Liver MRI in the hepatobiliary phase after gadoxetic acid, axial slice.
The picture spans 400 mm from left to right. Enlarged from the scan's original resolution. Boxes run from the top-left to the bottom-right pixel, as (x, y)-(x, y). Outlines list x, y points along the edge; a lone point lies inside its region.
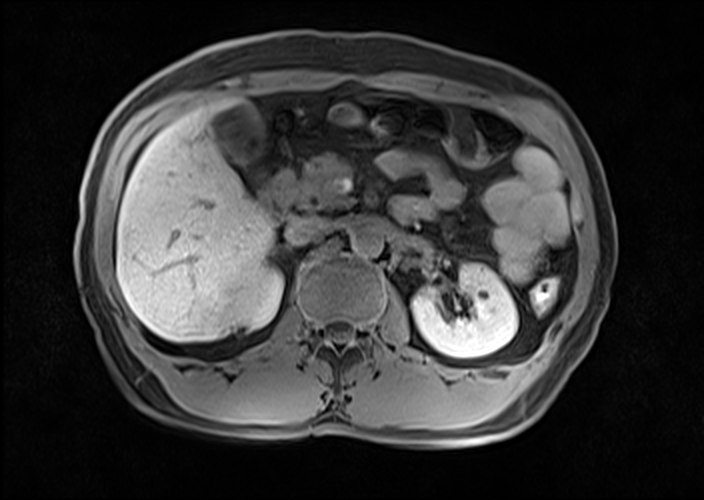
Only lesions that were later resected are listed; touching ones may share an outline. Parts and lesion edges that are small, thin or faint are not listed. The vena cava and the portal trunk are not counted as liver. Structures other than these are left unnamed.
The liver lies at (118, 108)-(271, 341). The right paraspinal muscle group (erector spinae) is seen at (176, 346)-(329, 421). The left paraspinal muscle group (erector spinae) occupies (346, 358)-(507, 423).
No resected lesion lies on this slice.